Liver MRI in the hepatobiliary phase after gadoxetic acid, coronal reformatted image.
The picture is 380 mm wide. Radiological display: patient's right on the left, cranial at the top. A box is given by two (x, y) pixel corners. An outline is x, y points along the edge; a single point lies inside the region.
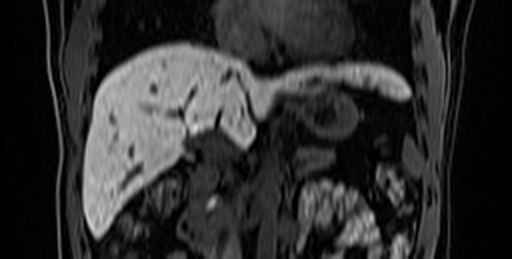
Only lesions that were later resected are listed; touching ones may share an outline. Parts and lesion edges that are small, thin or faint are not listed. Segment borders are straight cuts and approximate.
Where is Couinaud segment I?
Outline (228, 81) (240, 81) (251, 94) (243, 99) (249, 106) (249, 120) (255, 122) (257, 132) (253, 144) (248, 145) (246, 149) (237, 149) (234, 142) (228, 140) (230, 134) (216, 124) (228, 93) (232, 91) (226, 87).
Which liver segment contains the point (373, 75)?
Couinaud segment II.
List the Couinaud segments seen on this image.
Couinaud segments I, II, V and VIII.